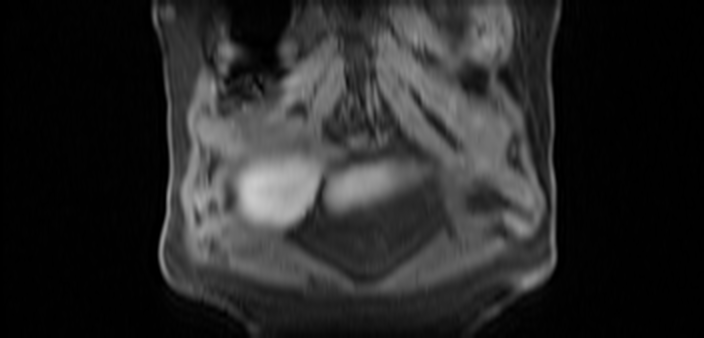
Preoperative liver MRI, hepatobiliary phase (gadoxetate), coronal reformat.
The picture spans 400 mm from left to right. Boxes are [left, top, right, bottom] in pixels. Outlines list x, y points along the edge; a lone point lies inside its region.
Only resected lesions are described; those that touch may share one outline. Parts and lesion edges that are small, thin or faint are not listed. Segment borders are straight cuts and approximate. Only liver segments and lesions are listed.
On this slice:
- Segment III: outline 353,169 390,169 395,178 388,189 383,189 381,194 371,194 368,200 355,200 352,205 333,205 330,199 332,180 338,180 341,174 350,174
- Segment IV: outline 283,158 298,158 301,164 312,164 317,170 317,183 307,202 311,209 301,212 303,220 296,226 269,226 266,221 251,221 240,194 244,175 257,164 280,164
No resected lesion lies on this slice.